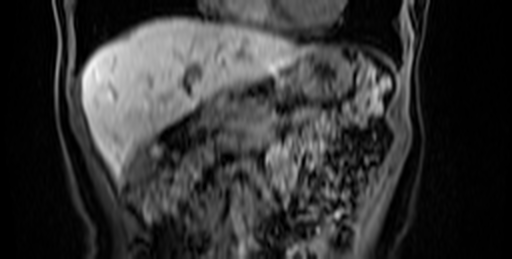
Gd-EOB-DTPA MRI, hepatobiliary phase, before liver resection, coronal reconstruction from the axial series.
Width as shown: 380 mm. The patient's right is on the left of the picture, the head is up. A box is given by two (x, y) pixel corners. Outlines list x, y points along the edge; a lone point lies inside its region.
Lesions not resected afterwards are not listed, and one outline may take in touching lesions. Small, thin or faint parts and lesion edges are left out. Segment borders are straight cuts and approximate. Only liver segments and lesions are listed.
{"S2": "(236, 47)", "S3": "(212, 80)", "S4": "(177, 45)", "S5": "(115, 131)", "S8": "(112, 79)"}
This slice passes through no resected lesion.